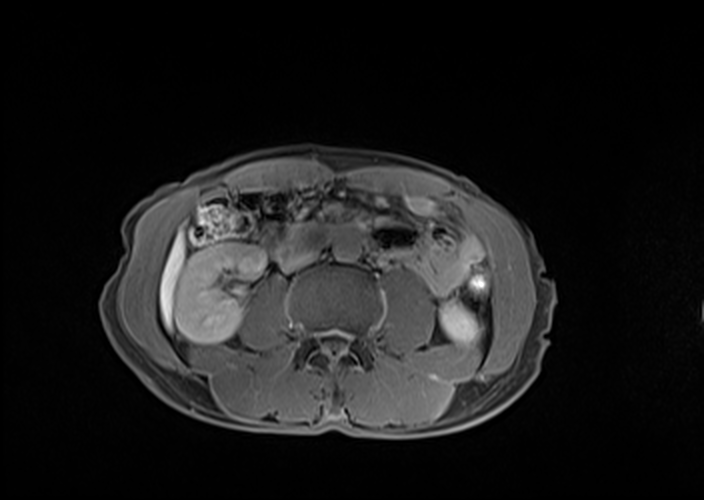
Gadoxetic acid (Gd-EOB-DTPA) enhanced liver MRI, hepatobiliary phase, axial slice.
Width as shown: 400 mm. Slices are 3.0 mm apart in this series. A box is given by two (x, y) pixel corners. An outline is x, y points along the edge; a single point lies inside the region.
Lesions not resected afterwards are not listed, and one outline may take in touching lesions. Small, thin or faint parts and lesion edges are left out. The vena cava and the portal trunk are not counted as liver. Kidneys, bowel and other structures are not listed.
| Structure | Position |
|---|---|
| liver | outline (178, 236) (183, 242) (183, 259) (179, 264) (173, 291) (171, 292) (171, 313) (169, 319) (166, 319) (162, 311) (162, 298) (160, 297) (162, 295) (162, 280) |
| right paraspinal muscle group | outline (280, 362) (294, 372) (311, 376) (314, 370) (319, 370) (327, 376) (327, 385) (319, 392) (321, 417) (317, 423) (286, 423) (282, 414) (275, 411) (265, 421) (240, 421) (214, 393) (216, 372) (253, 370) |
| left paraspinal muscle group | outline (384, 358) (397, 358) (428, 382) (451, 388) (441, 417) (436, 417) (429, 425) (358, 425) (352, 419) (350, 392) (342, 383) (342, 376) (352, 368) (367, 374) |